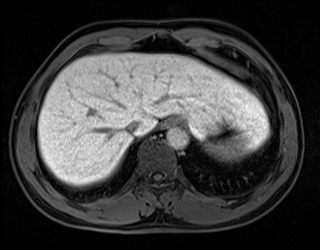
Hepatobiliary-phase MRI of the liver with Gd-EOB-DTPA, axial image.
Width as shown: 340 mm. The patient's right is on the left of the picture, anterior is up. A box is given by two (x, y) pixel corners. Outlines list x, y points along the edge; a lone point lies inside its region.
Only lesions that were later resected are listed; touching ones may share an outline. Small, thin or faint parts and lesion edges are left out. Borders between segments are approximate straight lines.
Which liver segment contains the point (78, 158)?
Segment VII.
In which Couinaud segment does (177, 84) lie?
Segment II.
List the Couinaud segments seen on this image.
Segments I, II, IV, VII and VIII.
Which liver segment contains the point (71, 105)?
Segment VIII.
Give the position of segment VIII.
Outline (64, 69) (134, 114) (133, 120) (124, 128) (39, 133) (39, 117) (46, 95) (57, 76).
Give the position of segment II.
(146, 54)-(268, 145).